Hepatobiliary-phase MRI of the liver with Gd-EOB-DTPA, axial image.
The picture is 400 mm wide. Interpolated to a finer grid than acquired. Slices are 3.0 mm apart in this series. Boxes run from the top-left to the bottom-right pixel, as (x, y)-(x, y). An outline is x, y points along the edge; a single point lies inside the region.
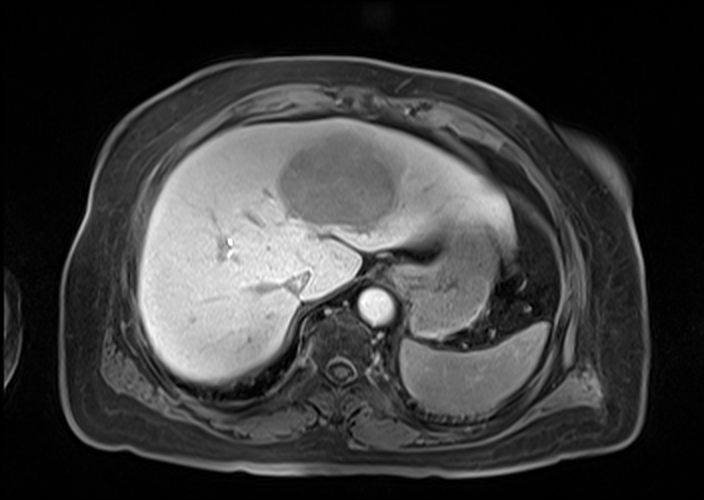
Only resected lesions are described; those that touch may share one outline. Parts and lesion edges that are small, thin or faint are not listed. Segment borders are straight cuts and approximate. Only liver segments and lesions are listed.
Findings:
- Segment 1: outline (328, 238) (355, 250) (361, 256) (361, 265) (351, 281) (342, 283) (321, 297) (300, 299) (300, 294) (310, 279) (310, 274) (306, 271) (306, 254) (312, 246)
- Segment 2: outline (330, 118) (351, 118) (419, 138) (483, 174) (509, 206) (513, 241) (504, 243) (489, 225) (477, 221) (450, 223) (397, 247) (373, 251) (362, 251) (345, 239) (333, 233) (330, 235)
- Segment 4: outline (312, 120) (329, 120) (331, 237) (312, 245) (302, 257) (194, 150) (234, 130) (258, 124)
- Segment 7: outline (138, 288) (287, 288) (299, 300) (299, 307) (293, 312) (277, 349) (265, 361) (231, 377) (208, 381) (186, 377) (162, 361) (140, 319)
- Segment 8: outline (192, 152) (296, 254) (305, 258) (303, 273) (292, 275) (285, 287) (138, 287) (138, 262) (152, 208) (166, 178)
- Hepatic lesion: outline (348, 126) (359, 128) (365, 134) (373, 153) (387, 166) (395, 186) (395, 201) (383, 217) (371, 223) (310, 223) (292, 213) (282, 201) (276, 176) (292, 156) (309, 148) (330, 130); in segment 2 with extension into segment 4; longest diameter 69 mm here; hypointense to the surrounding liver